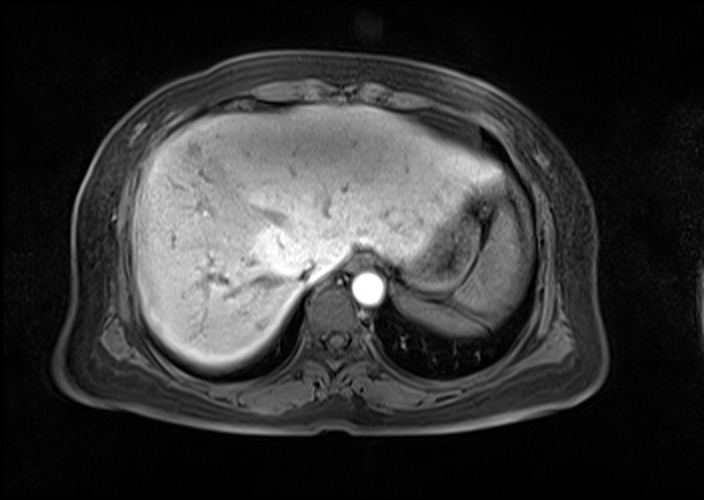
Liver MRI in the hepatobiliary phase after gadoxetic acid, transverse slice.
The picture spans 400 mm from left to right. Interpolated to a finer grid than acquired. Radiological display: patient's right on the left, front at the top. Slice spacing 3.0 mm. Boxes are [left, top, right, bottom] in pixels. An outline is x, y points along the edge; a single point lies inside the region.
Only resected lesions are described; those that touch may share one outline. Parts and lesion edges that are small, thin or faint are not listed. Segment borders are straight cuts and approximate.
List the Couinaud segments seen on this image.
S1, S2, S4, S7 and S8.
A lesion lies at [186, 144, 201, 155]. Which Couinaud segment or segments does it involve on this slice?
S8.
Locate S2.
Outline 338,106 369,106 388,116 409,120 434,138 501,168 501,179 472,195 427,244 419,263 413,267 396,265 367,245 352,245 343,237 330,237.
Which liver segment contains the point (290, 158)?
S4.
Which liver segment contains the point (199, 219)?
S8.
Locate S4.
Outline 314,106 337,106 337,115 329,243 310,255 206,120 218,116 277,118.
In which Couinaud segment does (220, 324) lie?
S7.